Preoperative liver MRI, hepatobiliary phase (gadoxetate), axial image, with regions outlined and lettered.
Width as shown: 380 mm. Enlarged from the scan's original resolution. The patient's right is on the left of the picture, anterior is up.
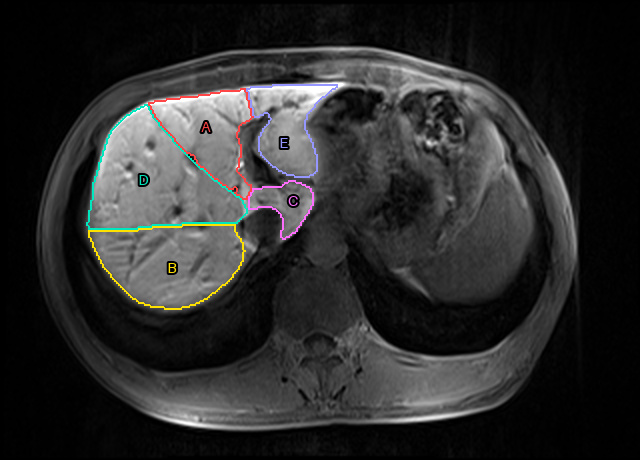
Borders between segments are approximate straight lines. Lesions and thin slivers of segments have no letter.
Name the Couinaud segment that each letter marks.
A: segment IV (left medial section)
B: segment VII (right posterior section, superior)
C: segment I (caudate lobe)
D: segment VIII (right anterior section, superior)
E: segment III (left lateral section, inferior)